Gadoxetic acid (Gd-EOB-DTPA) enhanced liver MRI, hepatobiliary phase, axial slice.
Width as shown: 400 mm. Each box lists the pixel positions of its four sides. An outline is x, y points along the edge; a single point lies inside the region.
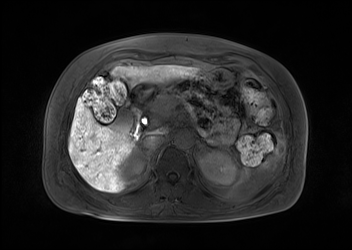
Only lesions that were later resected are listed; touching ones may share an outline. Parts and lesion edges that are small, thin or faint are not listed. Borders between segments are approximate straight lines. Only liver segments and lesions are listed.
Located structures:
- Segment I: (160, 131)
- Segment III: outline (156, 65) (196, 67) (199, 72) (192, 77) (177, 77) (162, 82) (144, 82) (135, 86) (131, 86) (121, 77) (110, 74) (110, 71) (116, 66)
- Segment V: outline (79, 97) (81, 98) (86, 108) (91, 112) (91, 115) (96, 121) (115, 133) (130, 136) (133, 139) (134, 145) (124, 149) (70, 155) (68, 151) (68, 138)
- Segment VI: outline (129, 148) (131, 148) (130, 153) (118, 167) (119, 176) (125, 183) (124, 189) (121, 192) (104, 192) (92, 187) (80, 175) (70, 157) (70, 156) (82, 154) (124, 150)